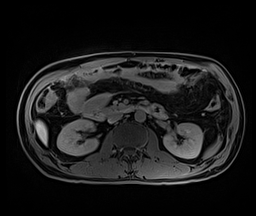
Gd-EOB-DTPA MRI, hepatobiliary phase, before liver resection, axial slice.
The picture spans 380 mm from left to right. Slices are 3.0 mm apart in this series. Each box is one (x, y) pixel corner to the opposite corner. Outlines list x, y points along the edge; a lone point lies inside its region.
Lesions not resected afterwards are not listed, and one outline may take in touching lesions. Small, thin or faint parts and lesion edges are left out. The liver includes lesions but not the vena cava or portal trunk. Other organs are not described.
The liver lies at outline 38,122 41,122 46,130 46,143 45,144 42,141 37,132 36,125. Spleen: outline 219,141 221,141 222,142 222,144 219,147 219,148 214,153 213,153 207,158 203,158 202,156 210,148 211,148 214,145 215,145. The right back muscle group (paraspinal) occupies outline 111,158 116,158 117,161 116,163 125,162 127,164 127,170 123,171 126,174 125,176 98,177 78,174 70,170 71,165 77,163 105,162. The left back muscle group (paraspinal) is seen at outline 144,159 153,160 156,163 164,164 170,167 186,165 189,167 189,171 171,177 146,178 144,175 140,177 136,175 138,171 134,170 132,164 138,160 142,162.
No resected lesion lies on this slice.